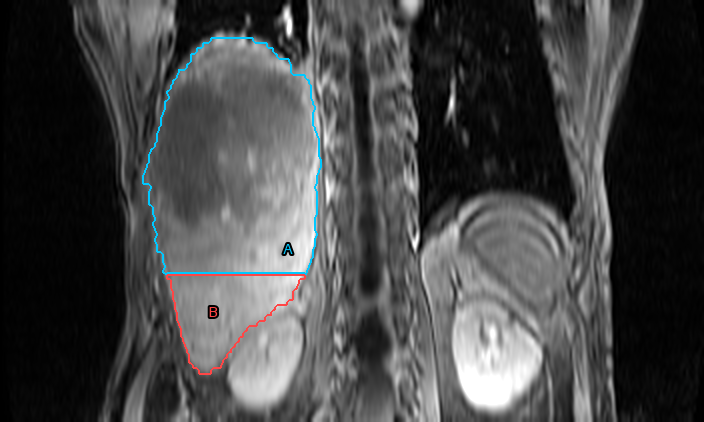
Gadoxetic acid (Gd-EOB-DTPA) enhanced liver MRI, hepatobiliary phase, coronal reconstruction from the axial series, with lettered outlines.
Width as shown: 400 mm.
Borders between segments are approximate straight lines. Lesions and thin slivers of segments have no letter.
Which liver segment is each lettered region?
A: segment VII
B: segment VI